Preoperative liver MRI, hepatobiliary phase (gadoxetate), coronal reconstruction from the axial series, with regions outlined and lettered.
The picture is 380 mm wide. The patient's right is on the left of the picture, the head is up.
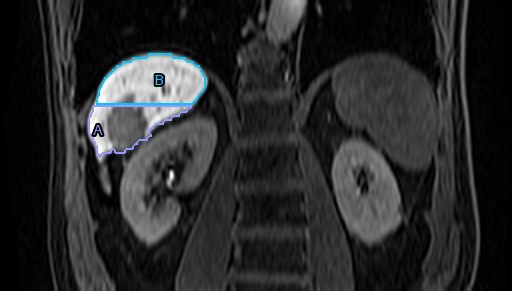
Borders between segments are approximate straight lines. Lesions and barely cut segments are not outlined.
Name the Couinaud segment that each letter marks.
A: S6
B: S7